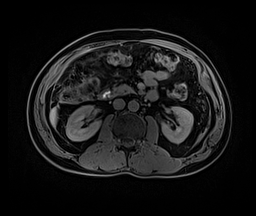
Preoperative liver MRI, hepatobiliary phase (gadoxetate), transverse slice.
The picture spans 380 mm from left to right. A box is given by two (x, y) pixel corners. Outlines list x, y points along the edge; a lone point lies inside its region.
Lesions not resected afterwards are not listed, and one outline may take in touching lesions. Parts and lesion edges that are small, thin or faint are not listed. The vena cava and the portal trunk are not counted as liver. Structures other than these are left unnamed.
The liver lies at (50, 106)-(57, 126). The right paraspinal muscle group lies at (79, 148)-(125, 169). The left paraspinal muscle group is seen at (132, 152)-(181, 172).
No resected lesion lies on this slice.